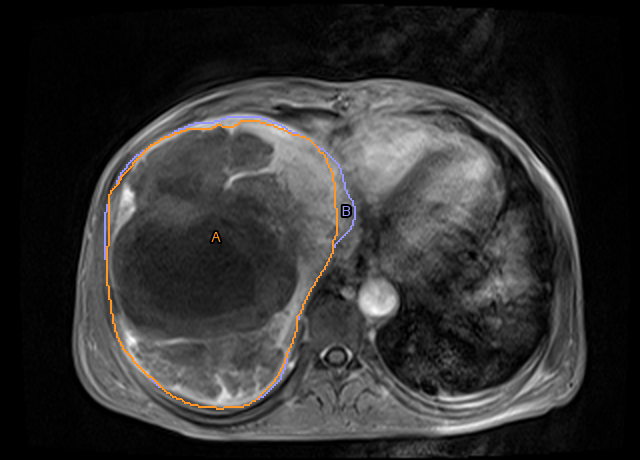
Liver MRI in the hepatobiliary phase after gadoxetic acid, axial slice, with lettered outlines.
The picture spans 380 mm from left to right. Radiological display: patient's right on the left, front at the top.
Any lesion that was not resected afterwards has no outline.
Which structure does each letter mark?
A: liver lesion (later resected)
B: liver